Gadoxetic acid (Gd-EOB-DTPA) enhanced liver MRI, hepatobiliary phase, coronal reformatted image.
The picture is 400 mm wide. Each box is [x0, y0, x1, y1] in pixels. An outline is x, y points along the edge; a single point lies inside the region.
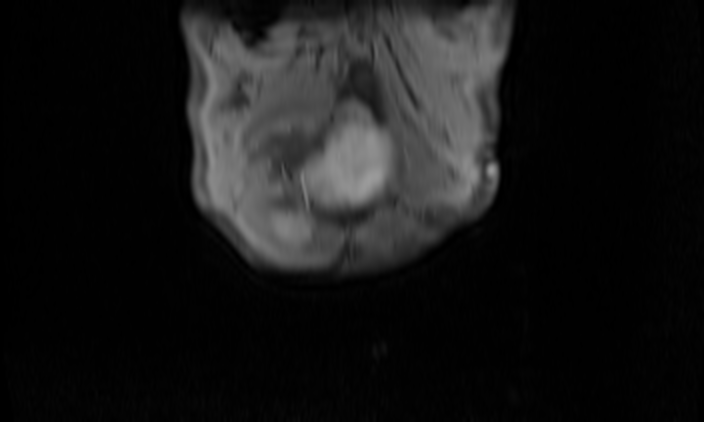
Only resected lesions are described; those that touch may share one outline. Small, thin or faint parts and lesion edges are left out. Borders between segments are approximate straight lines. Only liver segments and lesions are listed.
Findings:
- Segment IV: point (301, 239) and outline 322,106 367,106 369,119 363,125 388,132 387,148 401,148 391,164 391,183 379,191 387,199 331,205 328,199 296,193 306,188 302,159 322,153 324,138 336,125 316,119